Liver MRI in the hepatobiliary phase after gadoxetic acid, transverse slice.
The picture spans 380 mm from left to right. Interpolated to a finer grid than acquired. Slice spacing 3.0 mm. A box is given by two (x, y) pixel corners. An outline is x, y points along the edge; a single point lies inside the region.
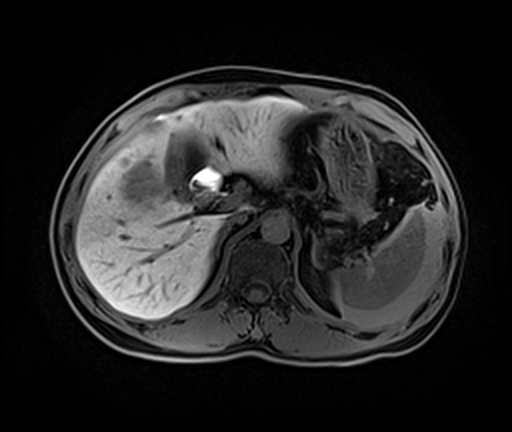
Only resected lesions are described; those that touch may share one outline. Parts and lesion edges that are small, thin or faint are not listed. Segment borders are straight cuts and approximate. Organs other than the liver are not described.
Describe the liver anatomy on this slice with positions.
Segment III: (216, 96)-(305, 183). Segment IV lies at outline (210, 100) (215, 100) (217, 110) (221, 169) (212, 163) (212, 158) (202, 147) (202, 142) (196, 139) (200, 132) (193, 125) (180, 123) (167, 132) (167, 149) (163, 159) (134, 139) (154, 118) (170, 112) (185, 112) (194, 104). Segment V: (78, 140)-(229, 233). Segment VI lies at (78, 232)-(219, 321). The focal liver lesion lies at (120, 158)-(129, 167) and (122, 160)-(161, 207), lying in segment V, 37 mm across on this slice (largest piece), hypointense to the surrounding liver.